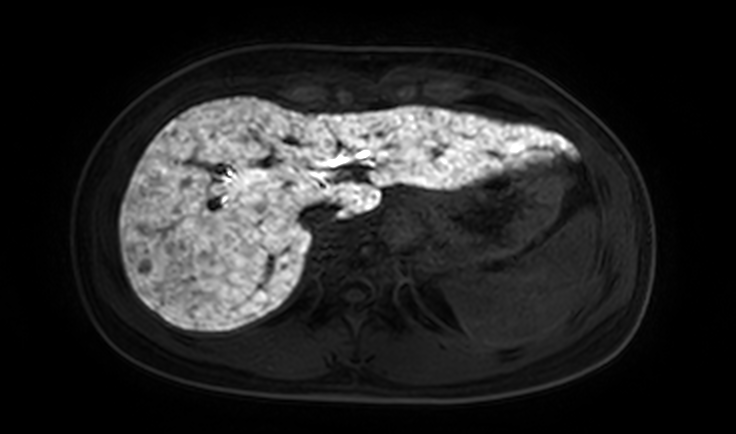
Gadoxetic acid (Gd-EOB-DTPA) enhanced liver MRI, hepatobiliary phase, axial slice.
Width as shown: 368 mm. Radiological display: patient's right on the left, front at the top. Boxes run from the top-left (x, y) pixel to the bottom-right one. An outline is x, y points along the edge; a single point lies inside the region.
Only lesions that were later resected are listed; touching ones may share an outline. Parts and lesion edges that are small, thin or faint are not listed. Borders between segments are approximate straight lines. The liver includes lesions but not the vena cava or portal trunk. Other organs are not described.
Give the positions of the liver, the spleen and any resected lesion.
The liver lies at outline 232,98 271,102 304,116 369,116 400,108 475,112 561,138 577,161 526,157 453,189 382,185 379,205 361,213 346,213 331,201 312,203 301,220 309,245 289,299 269,317 231,331 192,331 162,319 130,287 122,265 120,206 144,152 164,130 192,108. The spleen occupies outline 584,208 589,208 597,220 595,253 583,285 567,307 547,327 521,341 490,343 470,333 442,293 442,284 448,278 468,274 523,272 532,256.
No lesion that was later resected is cut by this slice.